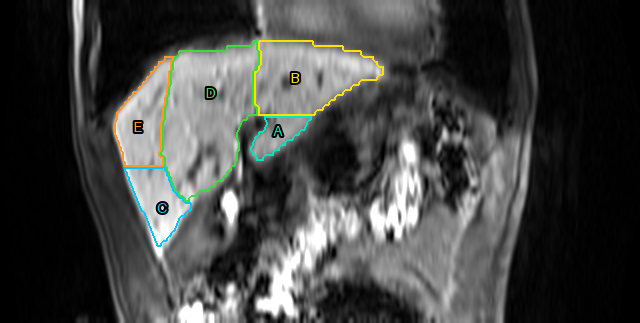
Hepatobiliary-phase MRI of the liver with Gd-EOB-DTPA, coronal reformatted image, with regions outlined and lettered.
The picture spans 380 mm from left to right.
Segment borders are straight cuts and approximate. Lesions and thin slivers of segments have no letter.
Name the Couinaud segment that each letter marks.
A: Couinaud segment III
B: Couinaud segment II
C: Couinaud segment V
D: Couinaud segment IV
E: Couinaud segment VIII